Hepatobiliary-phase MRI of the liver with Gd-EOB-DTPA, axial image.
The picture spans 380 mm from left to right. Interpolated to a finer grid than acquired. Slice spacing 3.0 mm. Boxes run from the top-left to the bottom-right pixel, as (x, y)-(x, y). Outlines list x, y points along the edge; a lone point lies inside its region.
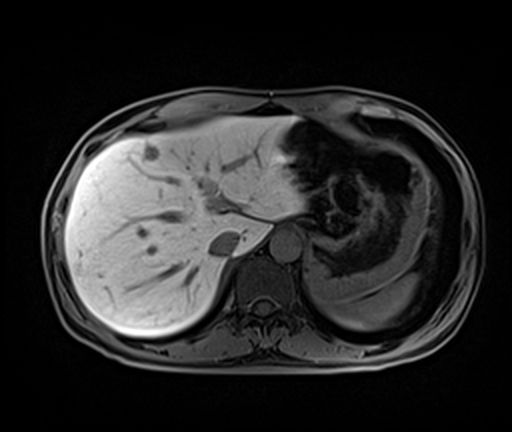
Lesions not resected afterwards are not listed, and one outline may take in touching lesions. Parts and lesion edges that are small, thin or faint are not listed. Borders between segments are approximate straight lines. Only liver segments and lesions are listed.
{"Couinaud segment I": "(216, 212)-(271, 255)", "Couinaud segment II": "outline (228, 116) (295, 118) (283, 132) (279, 149) (287, 158) (285, 169) (303, 202) (303, 207) (299, 211) (273, 221) (264, 221) (242, 213) (218, 191) (184, 130)", "Couinaud segment IV": "outline (174, 130) (185, 132) (191, 147) (217, 188) (217, 193) (211, 200) (211, 207) (219, 214) (215, 223) (197, 215) (172, 209) (86, 171) (88, 164) (100, 152) (120, 140)", "Couinaud segment VII": "outline (202, 250) (207, 250) (212, 256) (223, 260) (213, 299) (203, 315) (171, 333) (122, 333) (94, 315) (78, 295) (74, 285) (74, 280) (89, 280)", "Couinaud segment VIII": "outline (84, 170) (92, 176) (135, 192) (172, 210) (209, 220) (217, 226) (219, 235) (209, 244) (209, 249) (89, 279) (74, 279) (66, 259) (64, 236) (74, 192)", "lesion 1": "(72, 262)-(83, 273); in Couinaud segment VIII; longest diameter 9 mm here", "lesion 2": "(144, 144)-(159, 161); in Couinaud segment IV; longest diameter 14 mm here; hypointense to the surrounding liver"}